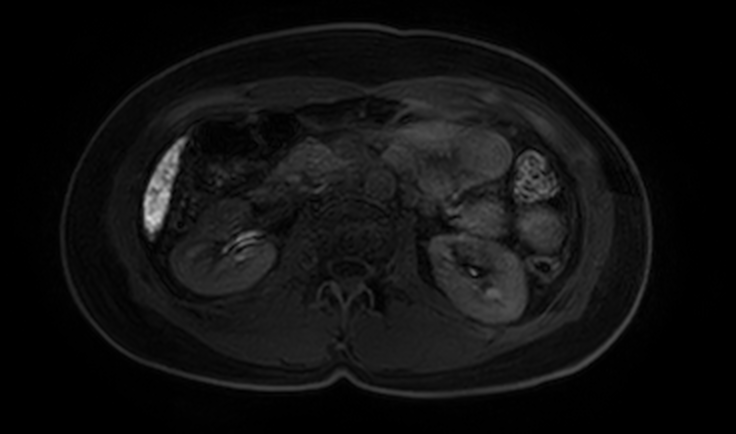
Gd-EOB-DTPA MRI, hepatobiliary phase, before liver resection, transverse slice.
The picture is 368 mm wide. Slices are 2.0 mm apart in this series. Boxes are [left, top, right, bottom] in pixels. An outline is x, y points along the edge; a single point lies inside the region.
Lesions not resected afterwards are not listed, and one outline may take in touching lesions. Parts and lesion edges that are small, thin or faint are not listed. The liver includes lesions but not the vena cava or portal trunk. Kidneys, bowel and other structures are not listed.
Anatomy and findings:
- Liver: outline 182,142 177,152 177,159 175,160 175,177 171,182 171,189 169,190 169,201 167,202 165,219 161,222 159,229 155,233 150,233 148,224 144,219 144,204 146,203 146,196 150,191 150,182 156,177 156,170 160,162 164,159 164,156 174,146
- Right paraspinal muscle group: [204, 288, 339, 363]
- Left paraspinal muscle group: [354, 302, 491, 367]